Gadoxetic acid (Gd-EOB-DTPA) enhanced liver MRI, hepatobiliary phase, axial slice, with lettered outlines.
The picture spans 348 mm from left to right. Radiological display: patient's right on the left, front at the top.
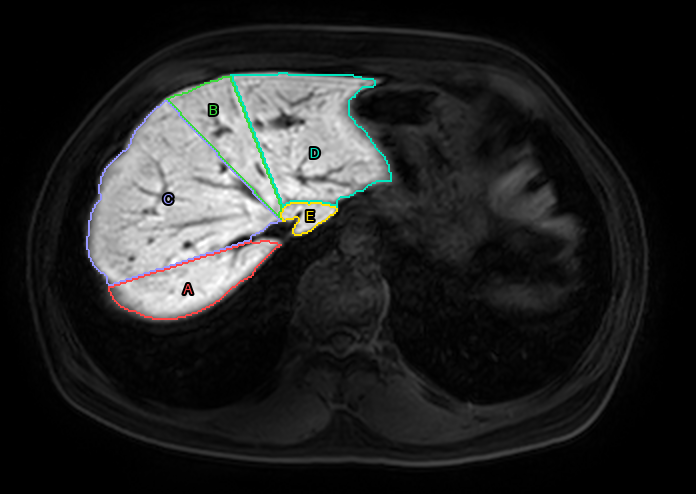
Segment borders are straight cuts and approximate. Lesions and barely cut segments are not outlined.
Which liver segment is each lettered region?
A: segment VII (right posterior section, superior)
B: segment IV (left medial section)
C: segment VIII (right anterior section, superior)
D: segment II (left lateral section, superior)
E: segment I (caudate lobe)